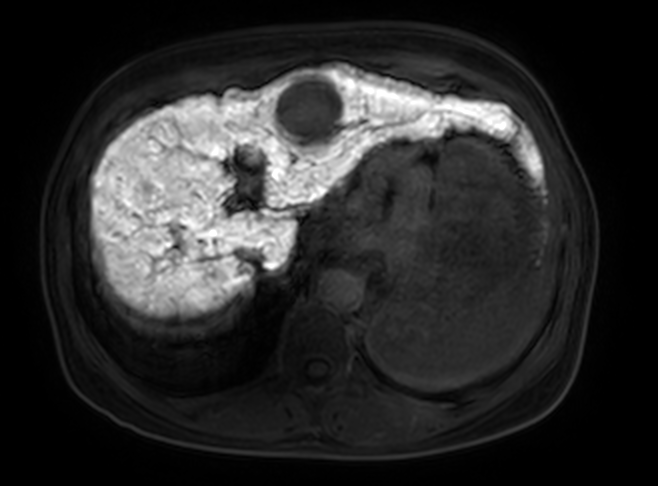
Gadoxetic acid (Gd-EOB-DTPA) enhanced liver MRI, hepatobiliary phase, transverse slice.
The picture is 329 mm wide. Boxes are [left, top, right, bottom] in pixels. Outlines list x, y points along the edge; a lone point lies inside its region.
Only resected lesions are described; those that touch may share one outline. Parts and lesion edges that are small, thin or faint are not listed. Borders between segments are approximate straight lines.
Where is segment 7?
Outline 232,254 251,264 253,273 249,279 253,281 231,303 189,321 144,319 124,309 102,281 106,276.
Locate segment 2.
Outline 326,64 343,64 434,96 507,106 537,140 541,177 505,141 475,131 442,131 376,145 327,197 276,209 264,191 268,160 251,145 236,145 228,90 253,90 272,78 313,72.
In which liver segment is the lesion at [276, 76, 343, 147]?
Segment 2.
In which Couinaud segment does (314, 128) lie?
Segment 2.
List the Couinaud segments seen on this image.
Segments 1, 2, 4, 7 and 8.